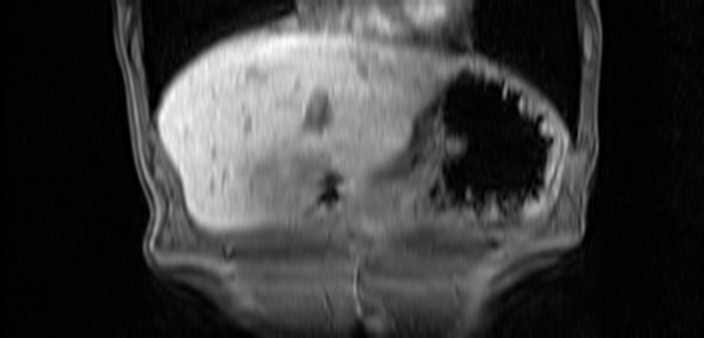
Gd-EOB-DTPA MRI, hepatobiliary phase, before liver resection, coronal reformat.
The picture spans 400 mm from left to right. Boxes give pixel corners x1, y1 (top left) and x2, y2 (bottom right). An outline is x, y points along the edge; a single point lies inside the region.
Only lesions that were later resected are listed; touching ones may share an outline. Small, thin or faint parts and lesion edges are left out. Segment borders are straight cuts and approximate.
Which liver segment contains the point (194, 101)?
Segment 8.
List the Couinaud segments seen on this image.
Segments 2, 3, 4, 5 and 8.
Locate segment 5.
Outline 158,132 238,132 245,138 245,167 241,183 235,186 237,231 209,231 206,226 194,225 188,196 184,194 174,159 168,157 168,149 160,141.
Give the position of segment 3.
Outline 327,100 429,101 409,122 409,151 391,157 392,168 379,170 393,180 411,180 411,194 359,204 346,194 338,170 324,167 326,154 310,146 312,122.
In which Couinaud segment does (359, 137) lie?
Segment 3.
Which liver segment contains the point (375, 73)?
Segment 2.